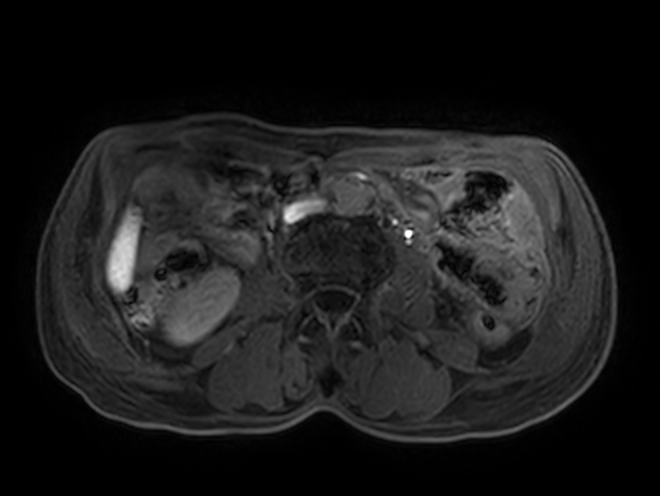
Gd-EOB-DTPA MRI, hepatobiliary phase, before liver resection, axial image.
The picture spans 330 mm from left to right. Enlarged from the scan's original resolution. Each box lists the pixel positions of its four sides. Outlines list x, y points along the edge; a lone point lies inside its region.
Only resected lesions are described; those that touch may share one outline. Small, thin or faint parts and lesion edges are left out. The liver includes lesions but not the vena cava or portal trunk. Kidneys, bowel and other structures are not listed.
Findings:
- Liver: left=108, top=218, right=137, bottom=289
- Right paraspinal muscle group: left=210, top=326, right=305, bottom=409
- Left paraspinal muscle group: left=352, top=342, right=449, bottom=417
This slice passes through no resected lesion.